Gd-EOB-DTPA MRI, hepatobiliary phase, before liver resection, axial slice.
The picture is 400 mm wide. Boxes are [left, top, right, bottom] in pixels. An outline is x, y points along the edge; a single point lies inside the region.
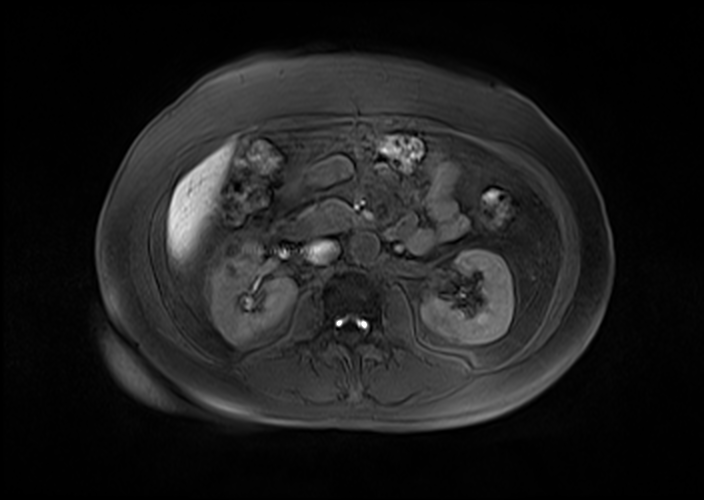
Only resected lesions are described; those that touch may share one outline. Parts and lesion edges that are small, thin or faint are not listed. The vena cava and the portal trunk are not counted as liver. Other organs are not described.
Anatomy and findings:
- Liver: outline 222,148 229,148 229,157 223,166 217,193 199,222 189,247 181,255 176,255 168,245 166,235 166,218 172,192 190,168 208,154 215,154
- Right paraspinal muscle group (erector spinae): (291, 378)
- Left paraspinal muscle group (erector spinae): (389, 380)
This slice passes through no resected lesion.